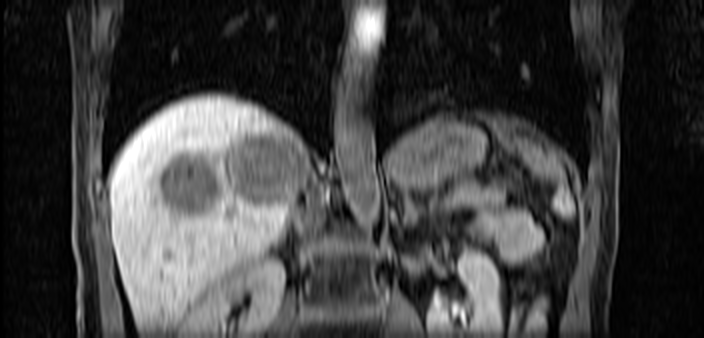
Liver MRI in the hepatobiliary phase after gadoxetic acid, coronal reformatted image.
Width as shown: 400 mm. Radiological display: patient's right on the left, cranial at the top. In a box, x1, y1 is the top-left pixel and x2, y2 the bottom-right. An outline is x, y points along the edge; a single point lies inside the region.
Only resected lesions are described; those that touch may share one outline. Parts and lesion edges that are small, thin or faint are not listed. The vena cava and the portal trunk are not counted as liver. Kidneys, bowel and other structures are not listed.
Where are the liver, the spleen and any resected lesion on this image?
The liver lies at x1=110 y1=95 x2=309 y2=337. The spleen occupies outline 519,148 542,148 546,158 552,158 555,164 565,170 567,183 557,184 555,179 535,179 532,170 538,169 540,165 535,158 532,163 529,163 526,157 522,157 522,154 518,151. The focal liver lesion lies at x1=158 y1=127 x2=309 y2=216, longest diameter 87 mm here, darker than the surrounding parenchyma.